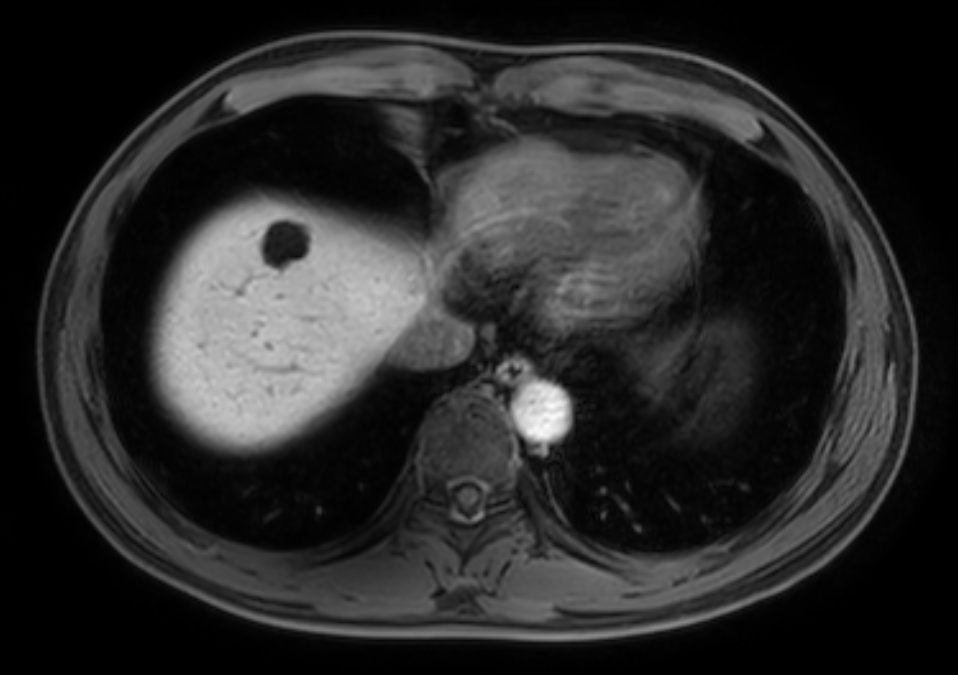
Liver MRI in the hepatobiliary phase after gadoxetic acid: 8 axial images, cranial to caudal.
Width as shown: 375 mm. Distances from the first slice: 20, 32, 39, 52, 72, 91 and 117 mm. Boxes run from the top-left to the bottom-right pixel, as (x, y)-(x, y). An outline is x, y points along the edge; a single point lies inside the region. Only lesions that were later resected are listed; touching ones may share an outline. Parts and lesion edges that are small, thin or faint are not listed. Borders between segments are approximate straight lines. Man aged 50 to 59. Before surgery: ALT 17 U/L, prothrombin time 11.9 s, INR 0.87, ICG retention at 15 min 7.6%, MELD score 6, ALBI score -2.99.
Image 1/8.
Shows segments II, IV, VII and VIII.
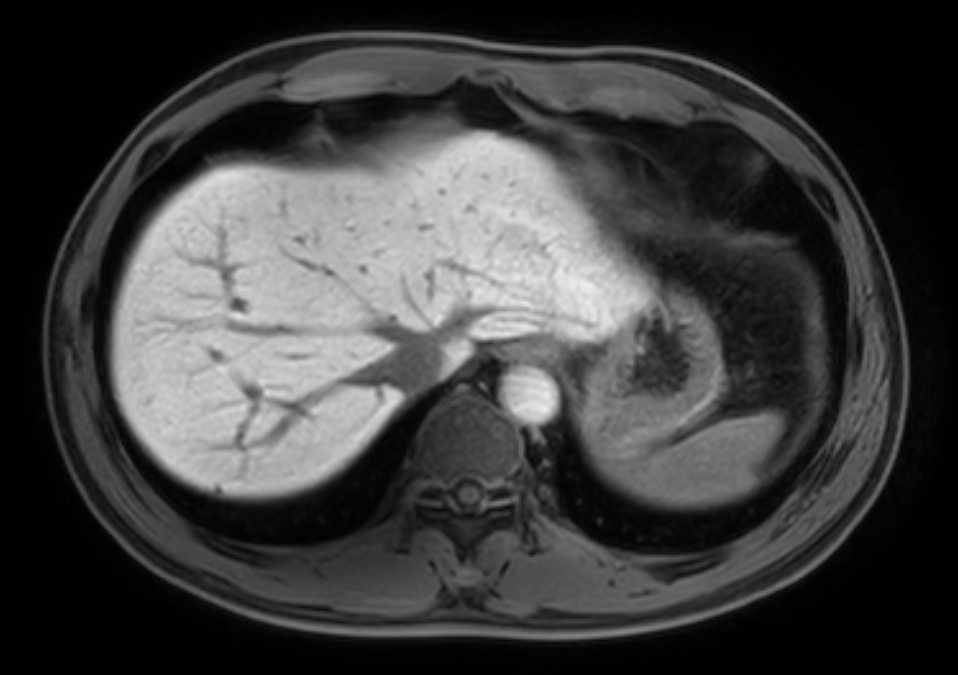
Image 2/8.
Shows segments I, II, IV, VII and VIII.
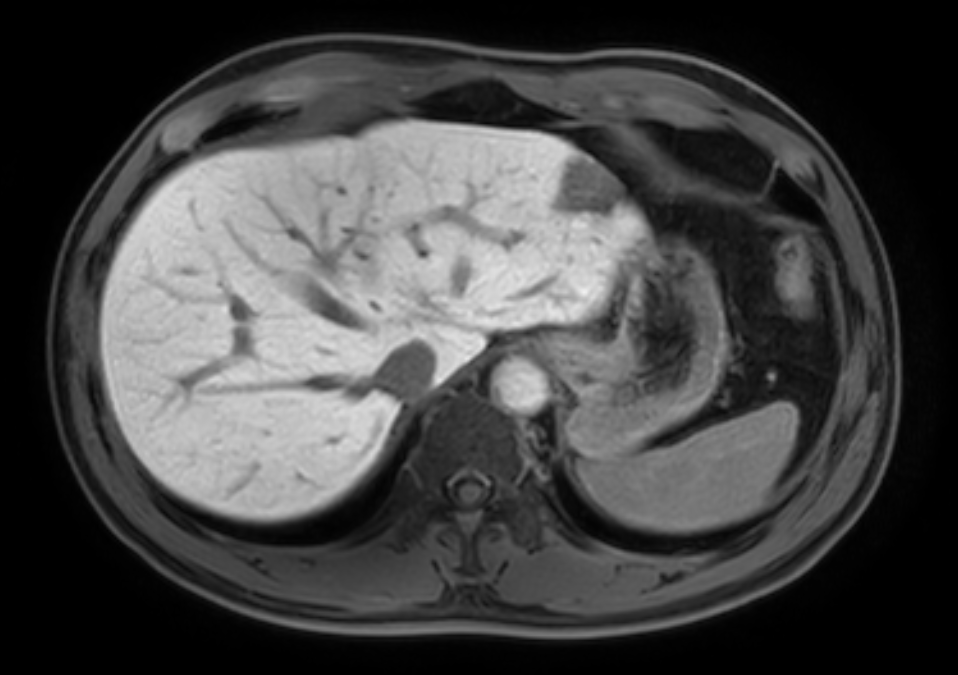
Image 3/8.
Shows segments I, II, IV, VII and VIII. Liver lesion at (552, 158)-(622, 216), lying in segment II, 29 mm across on this slice, hypointense to the surrounding liver.
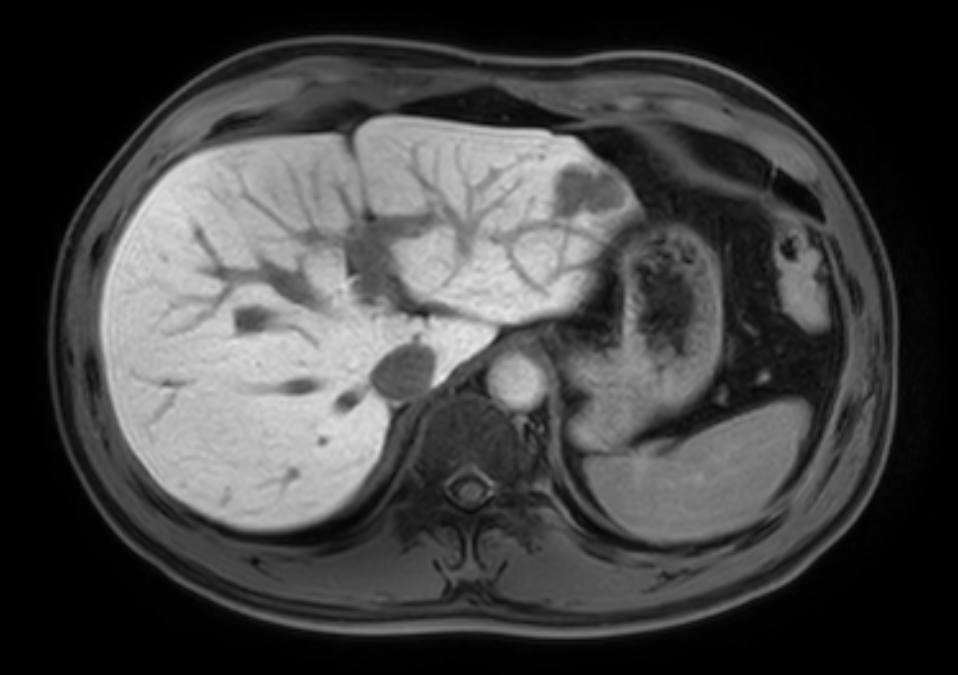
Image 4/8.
Shows segments I, III, IV, VII and VIII. Liver lesion at (553, 163)-(626, 218), lying in segment III, 30 mm across on this slice, hypointense relative to the liver.
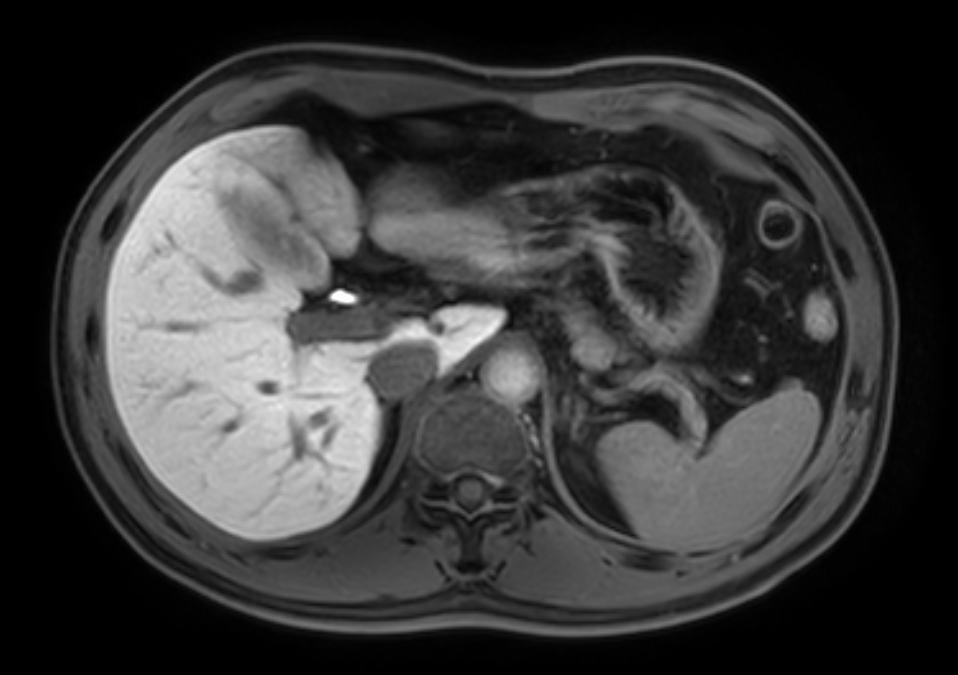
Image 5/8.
Shows segments I, III, IV, V and VI.
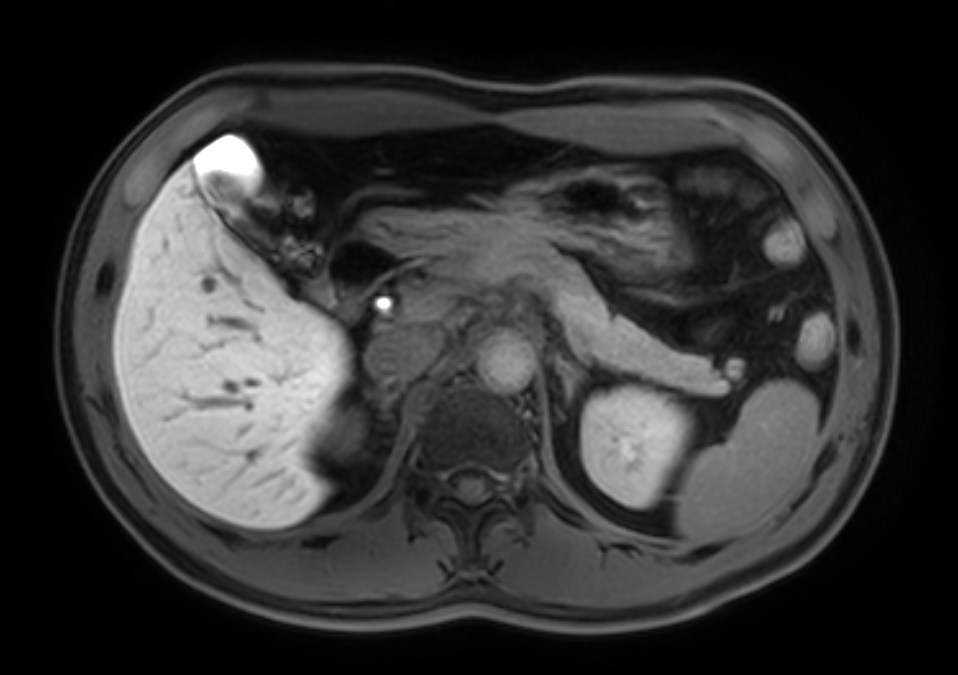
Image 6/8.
Shows segments V and VI.
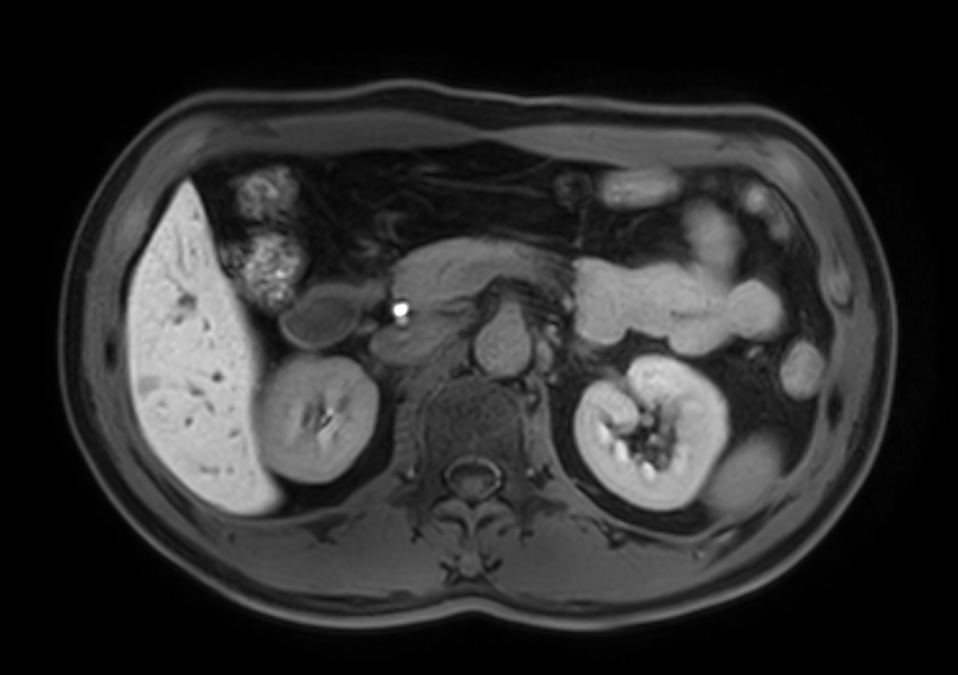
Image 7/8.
Shows segments V and VI.
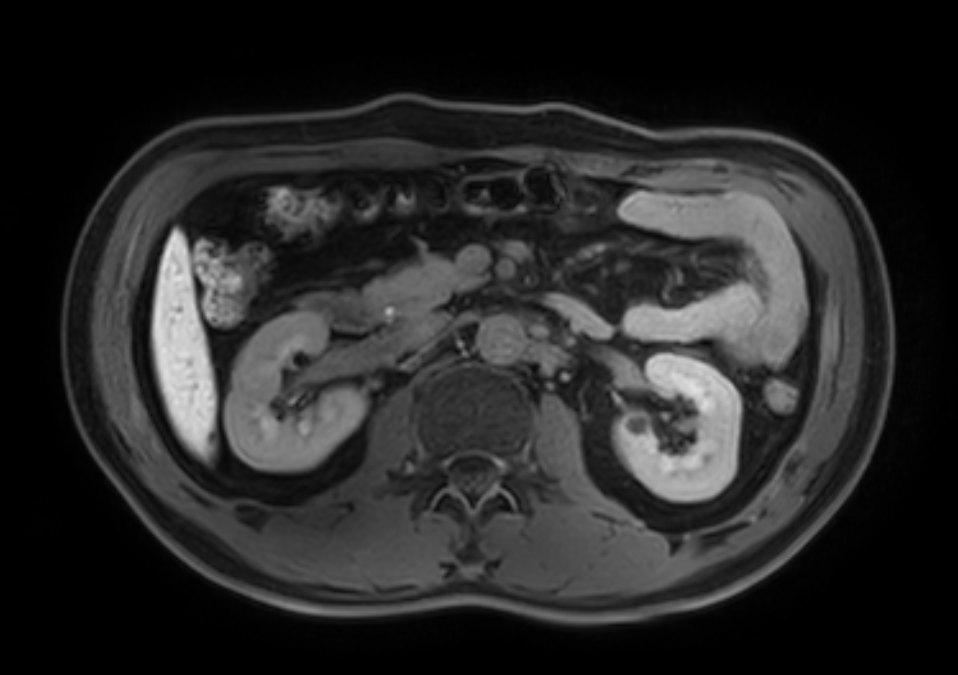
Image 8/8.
Shows the liver.
Summary: liver lesion in segments II and III, up to 30 mm across; later resected. Histology of the resected specimen: hepatocellular carcinoma.
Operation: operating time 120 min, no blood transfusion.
Outcome: no grade B/C post-hepatectomy liver failure.